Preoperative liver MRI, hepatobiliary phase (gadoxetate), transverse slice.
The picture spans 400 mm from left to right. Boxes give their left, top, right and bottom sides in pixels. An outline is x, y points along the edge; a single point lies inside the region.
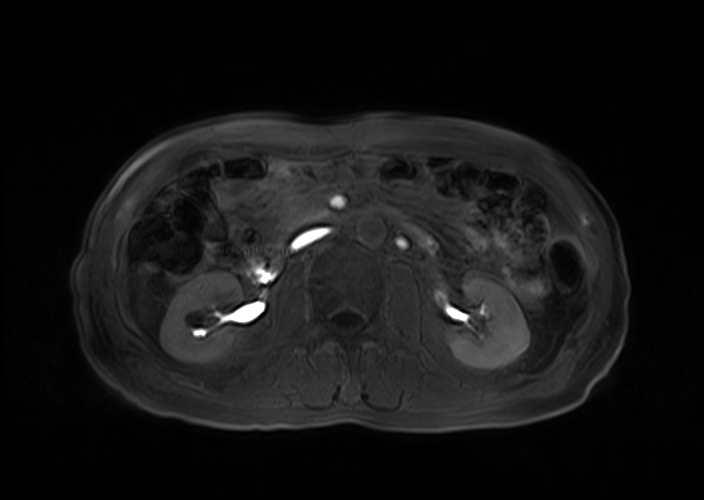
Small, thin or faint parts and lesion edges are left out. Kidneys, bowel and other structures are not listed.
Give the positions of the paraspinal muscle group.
The right paraspinal muscle group is seen at (317, 384). Left paraspinal muscle group: (422, 391).